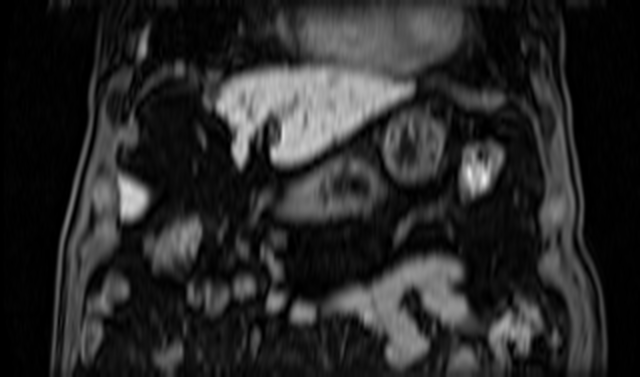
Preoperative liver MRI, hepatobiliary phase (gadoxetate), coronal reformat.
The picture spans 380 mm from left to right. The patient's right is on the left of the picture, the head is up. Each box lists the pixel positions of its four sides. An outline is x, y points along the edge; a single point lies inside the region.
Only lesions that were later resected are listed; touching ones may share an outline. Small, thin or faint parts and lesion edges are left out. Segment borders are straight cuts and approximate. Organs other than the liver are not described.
Segment II (left lateral section, superior) lies at (330, 94). Segment III (left lateral section, inferior): (294, 144). Segment IV (left medial section) lies at (133, 199) and (245, 102).